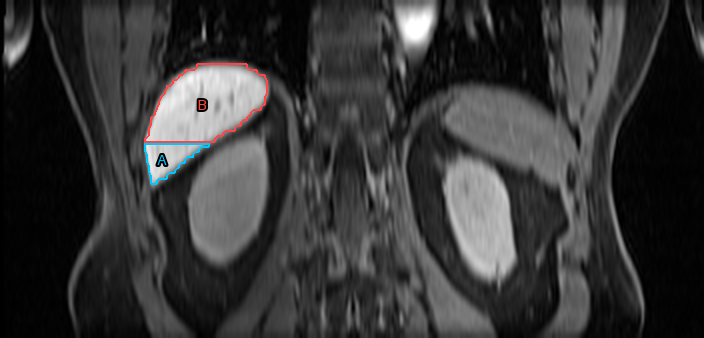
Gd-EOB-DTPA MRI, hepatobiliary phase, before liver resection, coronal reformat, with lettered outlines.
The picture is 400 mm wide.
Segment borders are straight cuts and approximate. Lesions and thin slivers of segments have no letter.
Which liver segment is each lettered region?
A: segment 6
B: segment 7